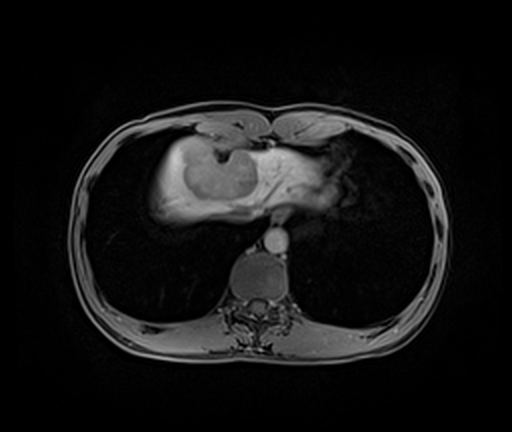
Preoperative liver MRI, hepatobiliary phase (gadoxetate), axial slice.
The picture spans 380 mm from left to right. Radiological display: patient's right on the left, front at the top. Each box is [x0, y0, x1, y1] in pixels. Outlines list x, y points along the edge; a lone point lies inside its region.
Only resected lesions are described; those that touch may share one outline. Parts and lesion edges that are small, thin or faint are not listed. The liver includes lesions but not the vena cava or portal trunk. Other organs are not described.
The liver is seen at outline 190,138 207,144 218,164 225,164 236,150 246,154 259,154 270,150 293,152 315,164 317,185 311,191 304,191 297,201 280,201 273,205 234,203 225,211 195,217 168,215 160,205 160,176 174,146. The lesion occupies outline 190,140 201,142 213,154 213,159 218,164 227,164 236,150 251,156 257,162 257,187 249,195 233,199 198,199 184,185 186,164 180,159 184,144, longest diameter 63 mm here, darker than the surrounding parenchyma.